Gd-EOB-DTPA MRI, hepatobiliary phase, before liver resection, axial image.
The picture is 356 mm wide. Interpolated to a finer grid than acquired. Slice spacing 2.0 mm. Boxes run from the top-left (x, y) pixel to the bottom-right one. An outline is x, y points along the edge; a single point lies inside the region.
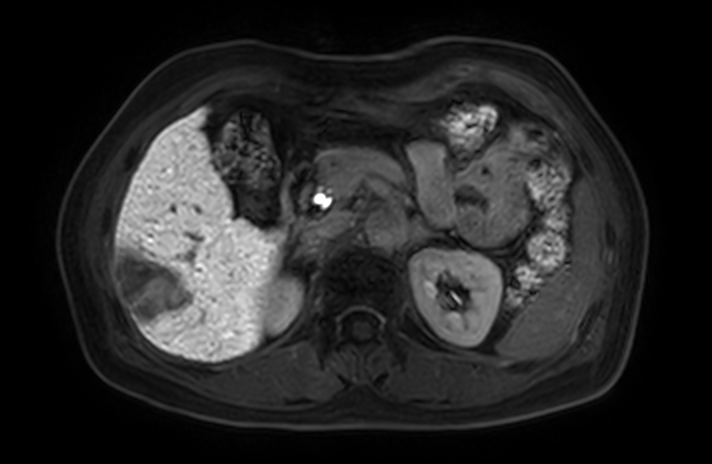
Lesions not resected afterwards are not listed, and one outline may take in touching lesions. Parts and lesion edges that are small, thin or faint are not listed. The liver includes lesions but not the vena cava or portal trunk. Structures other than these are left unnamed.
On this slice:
- Liver: outline 196,112 201,114 199,131 205,138 209,163 227,190 231,217 269,236 275,252 271,273 259,296 259,335 255,345 215,361 172,353 148,339 132,321 116,283 116,226 130,182 158,134
- Spleen: outline 578,184 589,188 597,208 595,283 589,301 553,351 531,359 502,357 498,346 520,308 529,306 532,296 541,294 544,284 572,263
- Right back muscle group (paraspinal): outline 304,348 315,348 324,370 340,352 353,352 357,362 355,373 351,377 337,374 343,389 335,397 254,403 249,399 232,397 208,385 210,380 259,374
- Left back muscle group (paraspinal): (430, 375)
- Liver lesion: outline 118,246 139,252 166,268 175,268 193,294 193,303 162,313 151,323 138,323 116,279; longest diameter 47 mm here; darker than the surrounding parenchyma